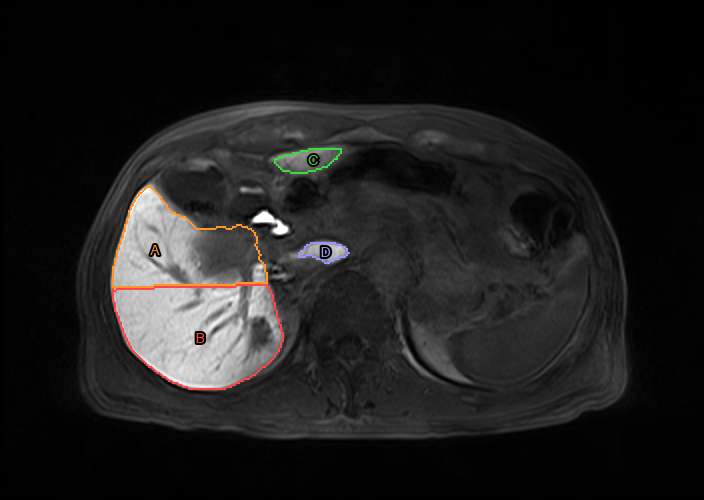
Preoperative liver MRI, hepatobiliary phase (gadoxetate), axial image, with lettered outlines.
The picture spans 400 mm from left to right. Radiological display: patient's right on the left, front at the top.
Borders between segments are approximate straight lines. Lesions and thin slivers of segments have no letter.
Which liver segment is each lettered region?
A: segment V (right anterior section, inferior)
B: segment VI (right posterior section, inferior)
C: segment III (left lateral section, inferior)
D: segment I (caudate lobe)